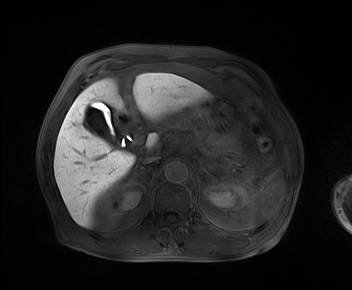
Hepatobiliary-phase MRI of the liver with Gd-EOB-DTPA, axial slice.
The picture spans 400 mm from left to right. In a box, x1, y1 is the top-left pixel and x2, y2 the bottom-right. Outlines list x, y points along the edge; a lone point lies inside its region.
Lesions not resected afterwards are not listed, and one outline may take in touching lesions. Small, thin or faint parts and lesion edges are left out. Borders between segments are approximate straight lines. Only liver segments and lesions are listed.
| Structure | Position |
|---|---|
| segment I (caudate lobe) | outline 152,132 154,132 155,133 158,134 158,136 157,137 157,140 154,144 153,147 151,149 149,149 146,146 146,142 147,141 147,137 148,136 148,135 |
| segment III (left lateral section, inferior) | outline 143,72 175,74 200,85 212,95 206,100 179,110 162,119 152,121 141,113 132,92 136,76 |
| segment IV (left medial section) | outline 108,77 111,77 116,83 117,90 123,100 123,106 121,108 115,108 101,100 93,100 90,103 82,95 82,93 89,86 |
| segment V (right anterior section, inferior) | outline 80,95 89,103 89,105 84,110 84,126 95,135 107,141 114,149 123,149 134,153 137,156 137,159 131,166 55,173 55,152 60,129 68,111 |
| segment VI (right posterior section, inferior) | outline 123,167 132,167 132,170 114,186 105,191 95,203 91,214 91,227 88,228 79,224 71,215 63,199 56,182 55,174 |